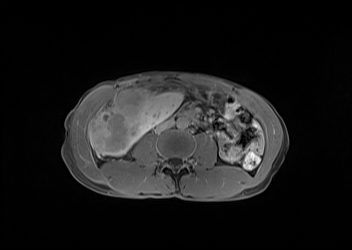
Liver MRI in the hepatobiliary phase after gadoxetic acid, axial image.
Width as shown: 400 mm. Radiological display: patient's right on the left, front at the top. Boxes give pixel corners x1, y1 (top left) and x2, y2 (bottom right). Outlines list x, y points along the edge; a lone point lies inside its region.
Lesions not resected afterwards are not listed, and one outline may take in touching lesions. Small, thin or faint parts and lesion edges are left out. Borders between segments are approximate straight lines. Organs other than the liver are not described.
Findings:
- Segment 4: (164, 104)
- Segment 5: (131, 105)
- Segment 6: (110, 135)
- Liver lesion: x1=90 y1=88 x2=149 y2=153; lying in segment 6 with extension into segment 5; 86 mm across on this slice